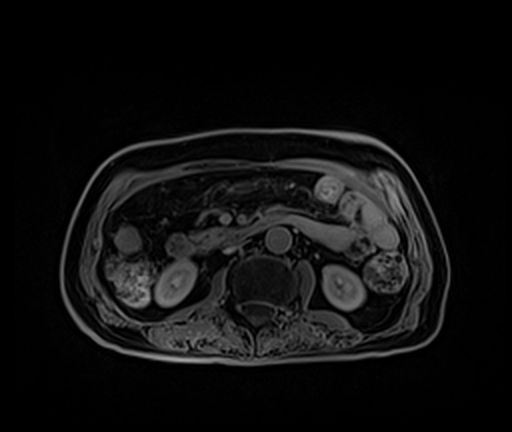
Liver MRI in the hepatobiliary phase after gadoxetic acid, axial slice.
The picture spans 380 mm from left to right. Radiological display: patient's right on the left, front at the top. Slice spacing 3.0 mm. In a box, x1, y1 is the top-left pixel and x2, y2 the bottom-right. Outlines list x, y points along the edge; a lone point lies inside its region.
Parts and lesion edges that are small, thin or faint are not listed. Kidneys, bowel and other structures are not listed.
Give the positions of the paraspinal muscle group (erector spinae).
Right paraspinal muscle group (erector spinae): x1=148 y1=302 x2=247 y2=353. The left paraspinal muscle group (erector spinae) lies at x1=262 y1=314 x2=361 y2=351.